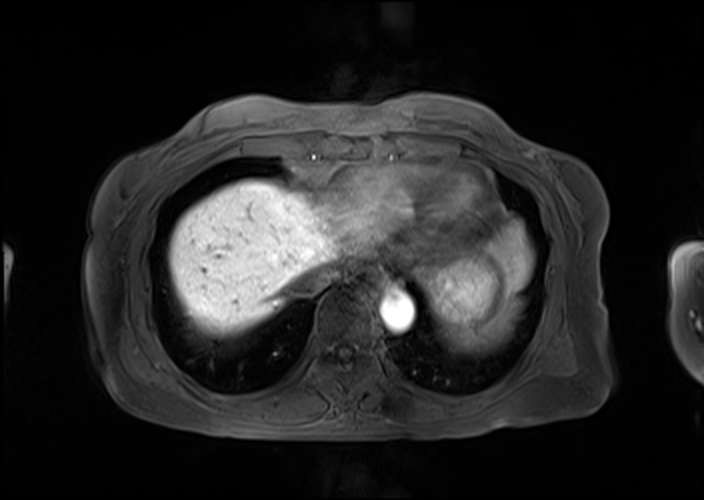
Preoperative liver MRI, hepatobiliary phase (gadoxetate), axial image.
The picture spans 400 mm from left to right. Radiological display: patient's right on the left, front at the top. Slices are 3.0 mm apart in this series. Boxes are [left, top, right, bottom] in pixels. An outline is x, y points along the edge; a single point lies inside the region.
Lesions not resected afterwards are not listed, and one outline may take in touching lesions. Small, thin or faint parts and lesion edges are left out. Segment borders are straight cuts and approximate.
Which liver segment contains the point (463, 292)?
Segment II.
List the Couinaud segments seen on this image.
Segments II, IV, VII and VIII.